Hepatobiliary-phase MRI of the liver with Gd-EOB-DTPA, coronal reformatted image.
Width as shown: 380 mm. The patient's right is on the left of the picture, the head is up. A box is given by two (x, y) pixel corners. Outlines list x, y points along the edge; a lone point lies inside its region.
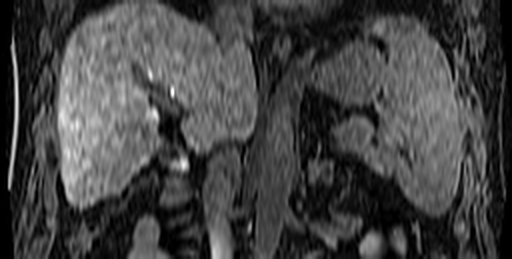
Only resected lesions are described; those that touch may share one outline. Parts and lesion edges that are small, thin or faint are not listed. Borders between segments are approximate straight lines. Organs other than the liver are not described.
Segment I is seen at outline (230, 45) (245, 45) (249, 49) (257, 94) (255, 120) (249, 136) (244, 137) (242, 141) (239, 137) (218, 137) (216, 141) (210, 141) (205, 145) (200, 132) (198, 106) (224, 49) (228, 49). Segment V lies at outline (60, 97) (146, 97) (151, 108) (155, 110) (159, 144) (155, 146) (145, 164) (131, 175) (117, 193) (103, 193) (87, 205) (72, 205) (68, 201) (62, 180) (62, 146) (58, 132) and outline (180, 97) (201, 97) (197, 106) (197, 120) (199, 122) (201, 140) (198, 141) (196, 145) (193, 145) (192, 142) (188, 140) (184, 132) (184, 126) (190, 116) (190, 110) (182, 104). Segment VIII lies at outline (120, 0) (157, 0) (172, 8) (178, 16) (200, 24) (211, 33) (221, 55) (202, 96) (177, 96) (170, 88) (151, 88) (145, 96) (60, 96) (62, 65) (72, 33) (89, 16) (95, 16).
No lesion that was later resected is cut by this slice.